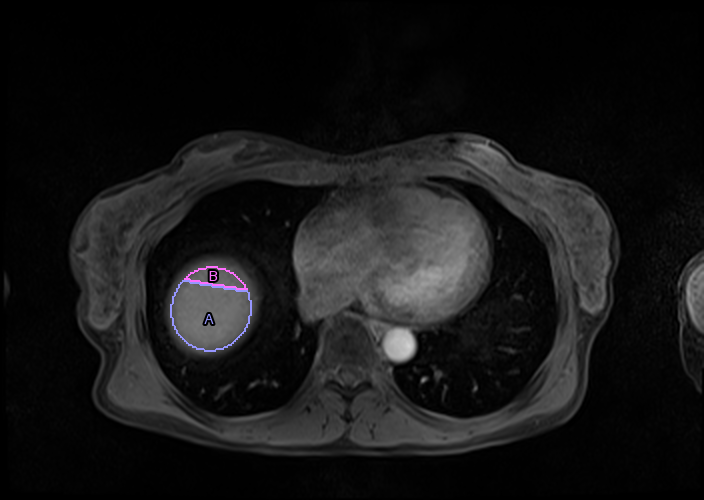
Liver MRI in the hepatobiliary phase after gadoxetic acid, axial slice, with regions outlined and lettered.
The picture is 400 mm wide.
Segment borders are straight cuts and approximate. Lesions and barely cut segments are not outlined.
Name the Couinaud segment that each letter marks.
A: segment VIII (right anterior section, superior)
B: segment IV (left medial section)